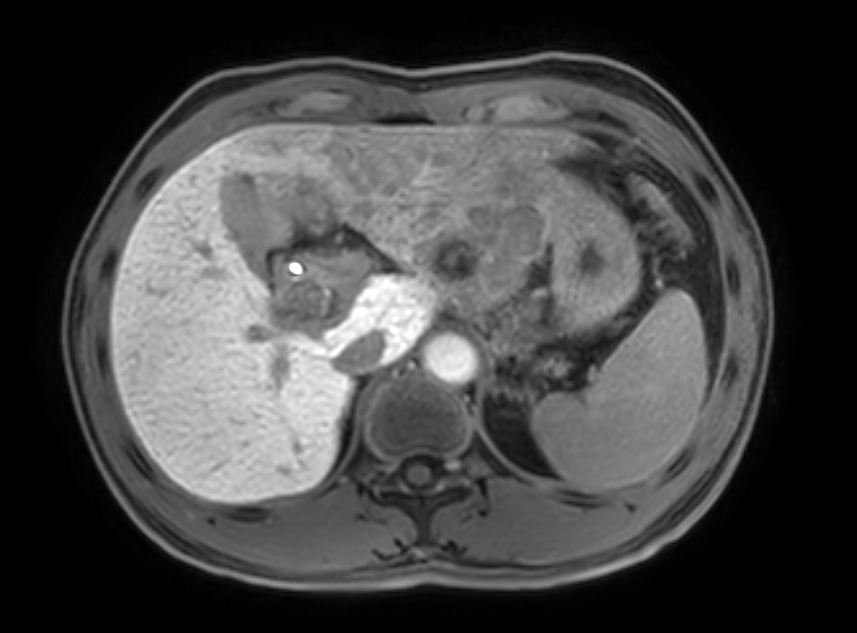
Liver MRI in the hepatobiliary phase after gadoxetic acid, axial image.
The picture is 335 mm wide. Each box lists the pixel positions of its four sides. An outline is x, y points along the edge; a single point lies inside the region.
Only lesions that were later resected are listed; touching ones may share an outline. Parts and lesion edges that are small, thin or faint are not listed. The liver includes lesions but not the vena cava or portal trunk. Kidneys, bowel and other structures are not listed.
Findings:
- Liver: outline (269, 126) (562, 126) (593, 139) (602, 155) (552, 162) (563, 180) (562, 217) (511, 297) (455, 310) (427, 282) (433, 313) (401, 355) (387, 358) (374, 333) (360, 335) (337, 354) (333, 369) (348, 382) (349, 396) (332, 458) (314, 485) (255, 502) (220, 501) (178, 486) (131, 428) (109, 352) (111, 297) (132, 232) (162, 188) (223, 138)
- Spleen: left=535, top=296, right=701, bottom=488
- Liver lesion 1: left=370, top=180, right=542, bottom=310; longest diameter 68 mm here
- Liver lesion 2: left=432, top=152, right=453, bottom=168; measuring 9 mm on this slice